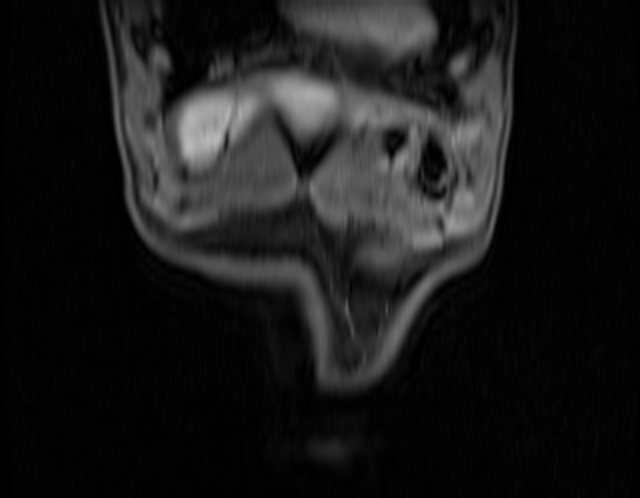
Liver MRI in the hepatobiliary phase after gadoxetic acid, coronal reconstruction from the axial series.
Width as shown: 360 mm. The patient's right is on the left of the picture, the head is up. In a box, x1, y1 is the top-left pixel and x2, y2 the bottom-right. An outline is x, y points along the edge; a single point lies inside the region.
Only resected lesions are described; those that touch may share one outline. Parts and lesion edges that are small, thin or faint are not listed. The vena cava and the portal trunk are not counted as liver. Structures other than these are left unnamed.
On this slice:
- Liver: outline 273,75 326,75 345,100 372,106 373,116 363,117 356,130 333,130 324,142 301,142 284,123 260,122 272,116 265,99 253,122 237,132 240,142 231,148 225,130 214,161 184,160 184,144 174,129 186,110 183,100 226,93 229,87 256,87
No lesion that was later resected is cut by this slice.